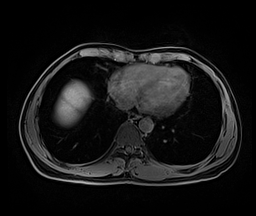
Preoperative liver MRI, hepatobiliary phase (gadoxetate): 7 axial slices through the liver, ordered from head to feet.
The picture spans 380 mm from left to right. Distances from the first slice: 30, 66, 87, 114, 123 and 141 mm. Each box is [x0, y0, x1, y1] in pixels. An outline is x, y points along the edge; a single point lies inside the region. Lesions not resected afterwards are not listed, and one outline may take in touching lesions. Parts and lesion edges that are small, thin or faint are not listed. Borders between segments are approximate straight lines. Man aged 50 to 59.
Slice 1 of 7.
Cuts segments VII and VIII.
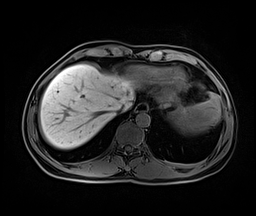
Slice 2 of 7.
Cuts segments I, II, IV, VII and VIII.
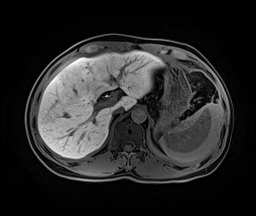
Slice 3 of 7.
Cuts segments I, III, IV, V and VI.
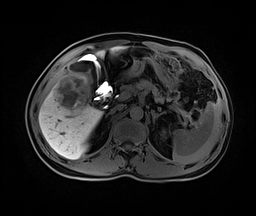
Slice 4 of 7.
Cuts segments III, IV, V and VI. Lesion at [53, 76, 87, 109], located in segment V, measuring 53 mm on this slice, darker than the surrounding parenchyma.
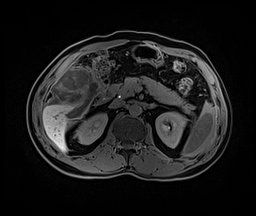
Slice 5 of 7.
Cuts segments V and VI. Lesion at [51, 71, 89, 105], in segment V, measuring 62 mm on this slice.
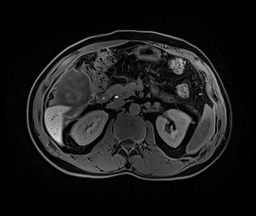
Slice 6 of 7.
Cuts segments V and VI. Lesion at [49, 70, 91, 106], located in segment V, longest diameter 70 mm here, darker than the surrounding parenchyma.
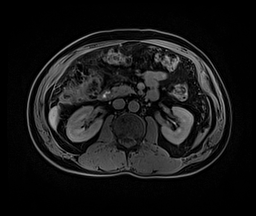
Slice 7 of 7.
Cuts the liver.
Summary: lesion in segment V, up to 73 mm across; later resected. Histology of the resected specimen: hepatocellular carcinoma. Non-tumoral liver on pathology: hepatitis.